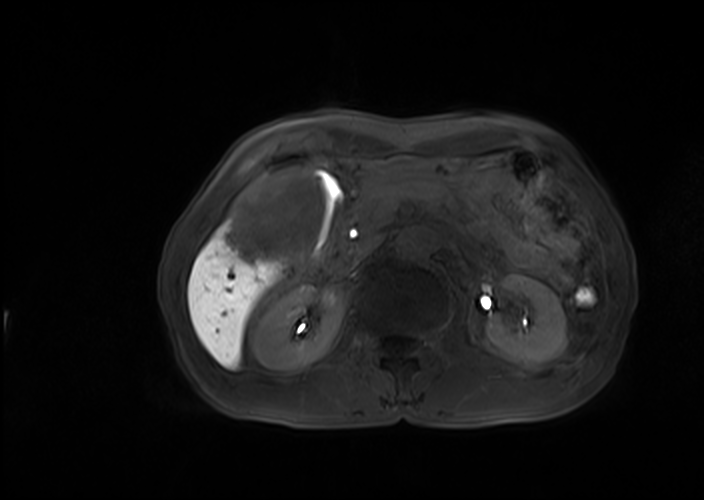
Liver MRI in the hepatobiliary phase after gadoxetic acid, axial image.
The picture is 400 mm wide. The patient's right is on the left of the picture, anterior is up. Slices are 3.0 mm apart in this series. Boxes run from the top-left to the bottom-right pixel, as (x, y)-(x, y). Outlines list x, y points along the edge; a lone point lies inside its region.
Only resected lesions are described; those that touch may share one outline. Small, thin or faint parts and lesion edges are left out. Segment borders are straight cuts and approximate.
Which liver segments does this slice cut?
Couinaud segments IV, V and VI.
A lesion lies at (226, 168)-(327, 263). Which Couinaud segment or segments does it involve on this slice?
Couinaud segment V, partly also Couinaud segment IV.
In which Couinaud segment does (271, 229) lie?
Couinaud segment V.
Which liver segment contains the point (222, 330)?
Couinaud segment VI.